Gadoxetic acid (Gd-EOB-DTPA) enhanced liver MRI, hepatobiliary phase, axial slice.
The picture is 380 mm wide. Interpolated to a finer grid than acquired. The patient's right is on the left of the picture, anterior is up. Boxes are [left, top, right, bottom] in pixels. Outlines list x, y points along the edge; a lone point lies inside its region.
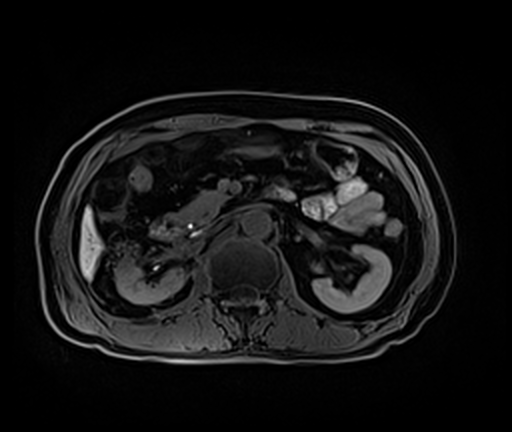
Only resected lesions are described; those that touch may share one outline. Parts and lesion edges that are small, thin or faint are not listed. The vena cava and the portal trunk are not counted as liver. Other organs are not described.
Liver: [80, 208, 101, 279]. Right paraspinal muscle group: [112, 298, 239, 351]. The left paraspinal muscle group is seen at [250, 300, 359, 347].